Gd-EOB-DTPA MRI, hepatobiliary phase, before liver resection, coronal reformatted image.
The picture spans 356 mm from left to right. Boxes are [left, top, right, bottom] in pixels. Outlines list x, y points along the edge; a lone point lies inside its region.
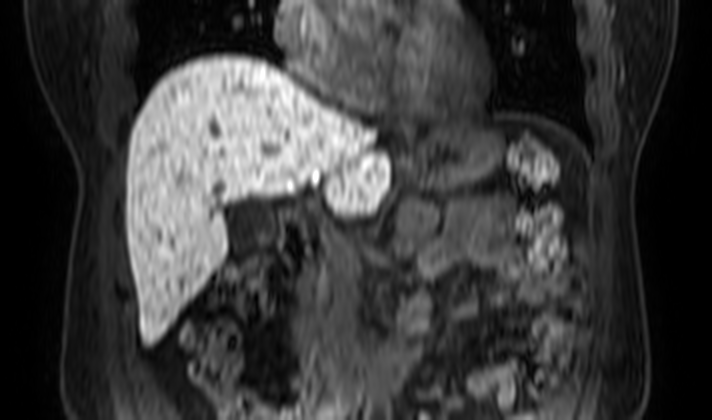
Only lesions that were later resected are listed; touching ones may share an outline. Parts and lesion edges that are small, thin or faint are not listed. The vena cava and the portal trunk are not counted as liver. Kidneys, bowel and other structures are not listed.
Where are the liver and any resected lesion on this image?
The liver occupies outline 201,56 252,56 262,60 323,108 338,112 363,132 372,132 371,146 387,157 389,182 377,206 358,215 343,215 334,210 326,198 322,175 286,191 253,191 242,199 233,199 223,209 227,250 221,262 181,305 159,338 145,343 126,230 130,141 134,125 156,85.
No resected lesion lies on this slice.